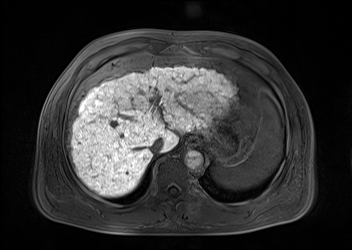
Hepatobiliary-phase MRI of the liver with Gd-EOB-DTPA, transverse slice.
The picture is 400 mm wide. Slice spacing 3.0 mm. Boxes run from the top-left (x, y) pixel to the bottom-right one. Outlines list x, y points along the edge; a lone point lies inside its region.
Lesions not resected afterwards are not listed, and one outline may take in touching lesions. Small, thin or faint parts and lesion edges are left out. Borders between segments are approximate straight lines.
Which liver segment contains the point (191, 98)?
Segment II (left lateral section, superior).
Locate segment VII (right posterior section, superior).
Outline 143,149 148,149 150,151 151,159 146,166 137,186 128,193 119,196 109,197 100,195 88,187 78,175 73,161 73,154.
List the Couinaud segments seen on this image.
Segments I, II, IV, VII and VIII.
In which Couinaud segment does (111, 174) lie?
Segment VII (right posterior section, superior).
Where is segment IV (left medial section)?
Outline 150,69 153,73 165,127 160,135 90,92 93,89 107,82 121,78 131,73 143,73.